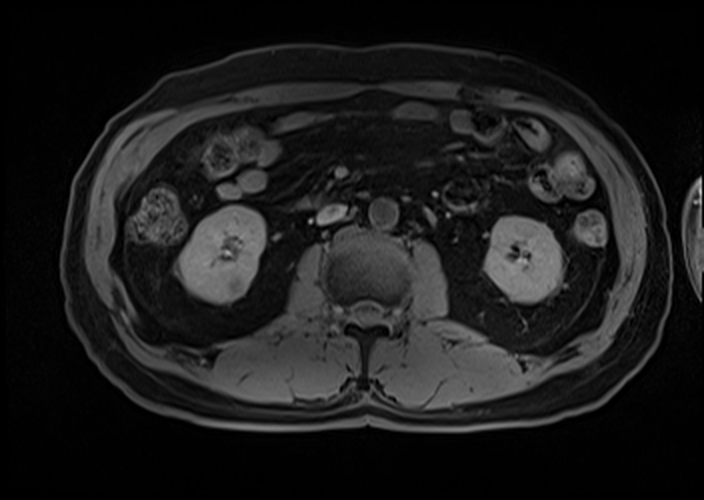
Liver MRI in the hepatobiliary phase after gadoxetic acid, transverse slice.
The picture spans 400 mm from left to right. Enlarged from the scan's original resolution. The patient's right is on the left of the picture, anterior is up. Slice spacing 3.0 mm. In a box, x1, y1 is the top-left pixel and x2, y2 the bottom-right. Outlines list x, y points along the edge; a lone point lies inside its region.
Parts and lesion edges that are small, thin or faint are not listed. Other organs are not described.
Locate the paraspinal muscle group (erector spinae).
Right paraspinal muscle group (erector spinae): x1=216 y1=334 x2=359 y2=399. Left paraspinal muscle group (erector spinae): x1=370 y1=336 x2=521 y2=405.